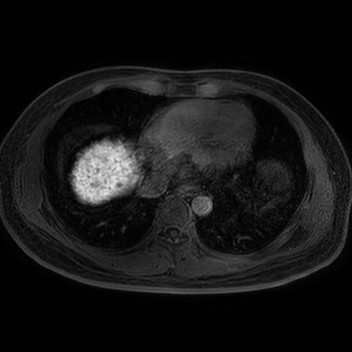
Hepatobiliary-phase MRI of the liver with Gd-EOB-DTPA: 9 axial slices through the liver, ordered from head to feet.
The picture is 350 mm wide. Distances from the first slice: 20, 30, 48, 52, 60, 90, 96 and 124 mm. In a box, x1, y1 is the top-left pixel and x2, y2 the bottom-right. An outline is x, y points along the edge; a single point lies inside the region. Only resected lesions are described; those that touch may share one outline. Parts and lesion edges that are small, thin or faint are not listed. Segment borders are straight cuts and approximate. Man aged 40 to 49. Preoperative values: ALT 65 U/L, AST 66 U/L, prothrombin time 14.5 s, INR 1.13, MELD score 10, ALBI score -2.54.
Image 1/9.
Cuts segments IV and VIII.
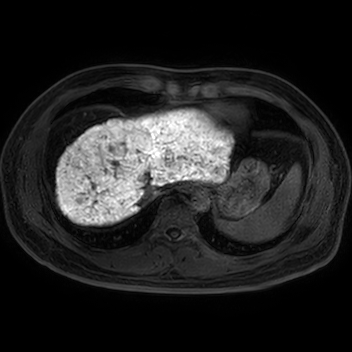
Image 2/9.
Cuts segments II, IV, VII and VIII.
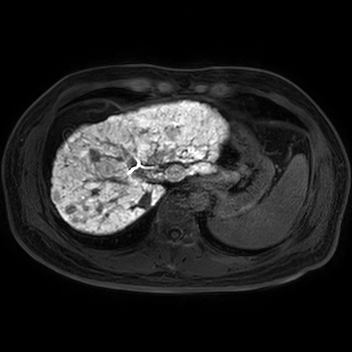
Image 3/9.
Cuts segments I, II, IV, VII and VIII.
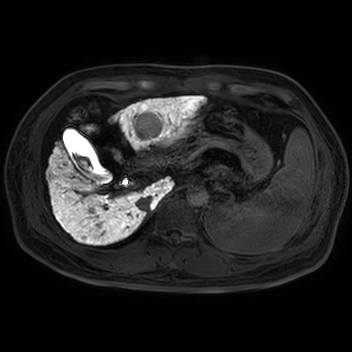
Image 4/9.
Cuts segments I, III, V and VI. Lesion at x1=134 y1=112 x2=162 y2=140, lying in segment III, measuring 30 mm on this slice, hypointense to the surrounding liver.
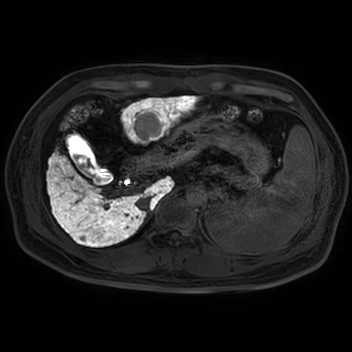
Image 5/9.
Cuts segments I, III, V and VI. Lesion at x1=134 y1=113 x2=162 y2=140, located in segment III, longest diameter 29 mm here, hypointense relative to the liver.
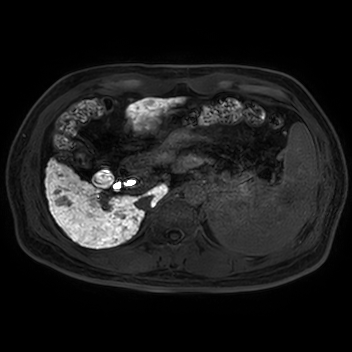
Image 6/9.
Cuts segments I, III, V and VI. Lesion at x1=136 y1=114 x2=155 y2=129, located in segment III, 20 mm across on this slice, hypointense relative to the liver.
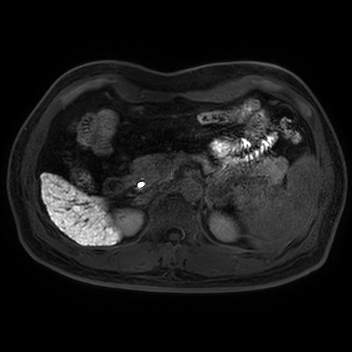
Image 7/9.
Cuts segments V and VI.
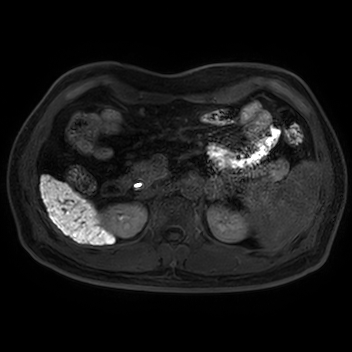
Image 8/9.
Cuts segments V and VI.
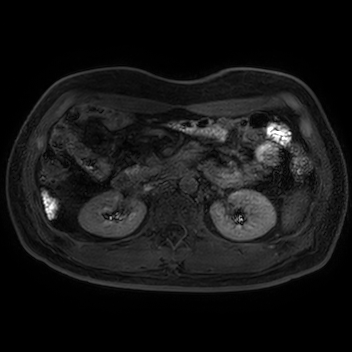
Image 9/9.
Cuts the liver.
Overall: lesion in segment III, up to 30 mm across; later resected. Pathology result on record: high-grade dysplastic nodules. Non-tumoral liver on pathology: fibrosis or cirrhosis.
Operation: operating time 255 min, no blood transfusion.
Outcome: no grade B/C post-hepatectomy liver failure.